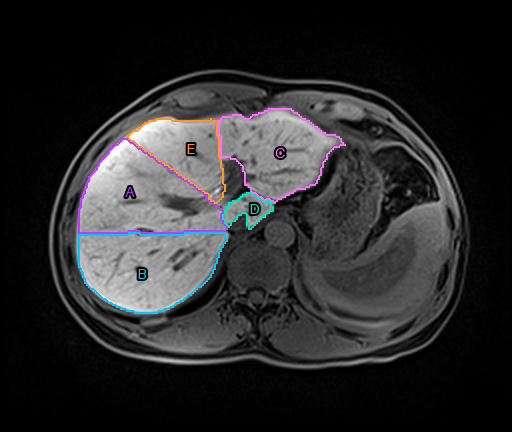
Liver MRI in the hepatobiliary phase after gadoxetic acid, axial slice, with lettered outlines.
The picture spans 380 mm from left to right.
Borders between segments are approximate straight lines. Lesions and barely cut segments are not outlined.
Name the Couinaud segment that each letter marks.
A: segment VIII (right anterior section, superior)
B: segment VII (right posterior section, superior)
C: segment III (left lateral section, inferior)
D: segment I (caudate lobe)
E: segment IV (left medial section)